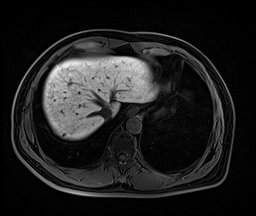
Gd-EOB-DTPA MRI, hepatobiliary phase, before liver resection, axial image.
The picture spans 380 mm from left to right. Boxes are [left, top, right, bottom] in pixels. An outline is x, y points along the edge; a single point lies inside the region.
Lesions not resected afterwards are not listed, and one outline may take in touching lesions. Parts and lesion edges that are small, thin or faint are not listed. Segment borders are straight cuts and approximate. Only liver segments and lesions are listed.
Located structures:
- Segment I (caudate lobe): [110, 101, 119, 115]
- Segment II (left lateral section, superior): [101, 56, 157, 102]
- Segment IV (left medial section): outline 90,58 100,58 110,95 110,99 107,103 97,101 97,104 100,107 48,77 56,66 65,61 72,59
- Segment VII (right posterior section, superior): outline 91,115 101,117 103,119 103,121 93,131 81,138 71,139 63,137 59,135 51,125 51,124 54,123 77,119
- Segment VIII (right anterior section, superior): outline 48,78 91,102 99,107 100,109 95,111 90,115 50,123 43,105 44,89